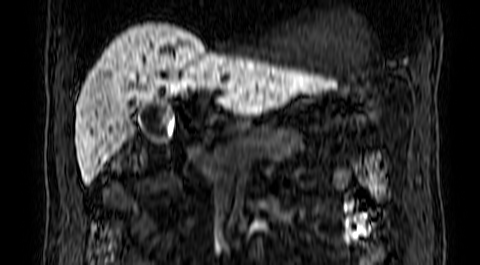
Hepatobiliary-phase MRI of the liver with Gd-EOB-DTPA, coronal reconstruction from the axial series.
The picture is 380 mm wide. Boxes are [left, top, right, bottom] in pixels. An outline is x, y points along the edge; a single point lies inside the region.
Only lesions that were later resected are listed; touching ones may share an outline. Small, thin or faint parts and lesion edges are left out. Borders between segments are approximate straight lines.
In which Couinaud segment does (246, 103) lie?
Couinaud segment III.
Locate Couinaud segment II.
Outline 208,53 232,58 252,58 253,61 273,63 274,66 301,68 302,71 319,73 320,76 332,78 335,81 335,87 331,87 330,90 207,90.
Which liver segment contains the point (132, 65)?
Couinaud segment VIII.
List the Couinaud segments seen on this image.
Couinaud segments II, III, IV, V and VIII.